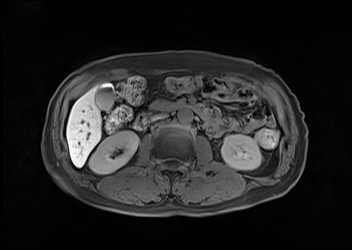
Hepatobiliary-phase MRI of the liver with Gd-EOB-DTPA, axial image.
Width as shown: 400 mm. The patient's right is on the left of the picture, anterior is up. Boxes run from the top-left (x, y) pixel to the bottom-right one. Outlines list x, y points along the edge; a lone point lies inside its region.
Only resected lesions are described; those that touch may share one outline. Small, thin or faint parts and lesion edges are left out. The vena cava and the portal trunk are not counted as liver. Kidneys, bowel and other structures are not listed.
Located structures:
- Liver: (66, 88) to (101, 167)
- Right paraspinal muscle group: (99, 174) to (167, 203)
- Left paraspinal muscle group: (173, 173) to (242, 204)